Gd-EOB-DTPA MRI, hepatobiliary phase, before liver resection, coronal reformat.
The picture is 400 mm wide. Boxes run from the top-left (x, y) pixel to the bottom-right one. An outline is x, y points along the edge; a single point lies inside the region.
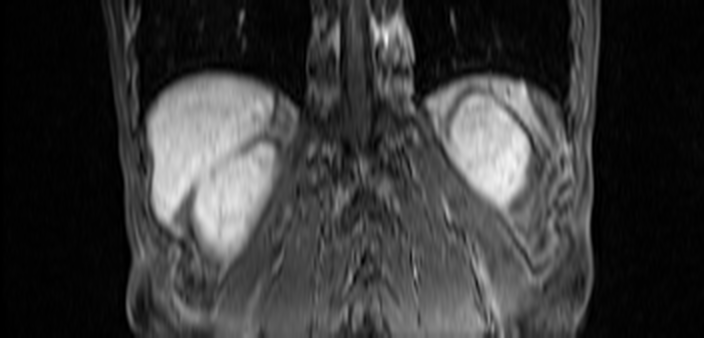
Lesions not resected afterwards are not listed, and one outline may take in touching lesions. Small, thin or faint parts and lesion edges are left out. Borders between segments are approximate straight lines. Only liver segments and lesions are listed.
S6 is seen at outline 148,132 251,132 251,135 236,152 221,157 208,173 191,180 191,188 185,191 175,212 173,225 165,226 158,220 152,199 154,154. S7 occupies (144, 69) to (275, 131).
No lesion that was later resected is cut by this slice.